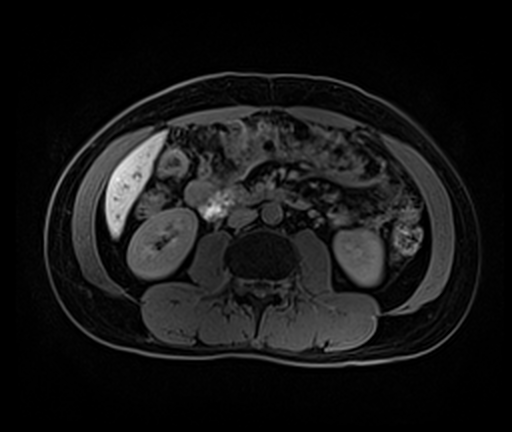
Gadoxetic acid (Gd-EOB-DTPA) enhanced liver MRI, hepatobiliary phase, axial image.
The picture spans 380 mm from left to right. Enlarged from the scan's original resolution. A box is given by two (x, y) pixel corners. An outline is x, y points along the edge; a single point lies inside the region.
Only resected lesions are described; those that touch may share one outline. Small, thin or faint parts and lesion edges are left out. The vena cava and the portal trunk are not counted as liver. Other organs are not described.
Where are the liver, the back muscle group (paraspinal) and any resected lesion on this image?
The liver is seen at outline (156, 134) (163, 134) (161, 147) (151, 162) (145, 183) (133, 198) (123, 218) (121, 231) (114, 235) (106, 219) (106, 194) (110, 178) (124, 158). The right back muscle group (paraspinal) is seen at outline (148, 300) (167, 300) (178, 304) (211, 300) (226, 316) (233, 316) (238, 308) (245, 308) (253, 322) (253, 335) (231, 343) (206, 343) (197, 337) (193, 343) (164, 343) (146, 327) (142, 319) (142, 304). The left back muscle group (paraspinal) occupies outline (300, 304) (371, 316) (375, 320) (375, 329) (363, 343) (353, 347) (324, 349) (317, 343) (305, 347) (272, 345) (264, 331) (266, 314) (274, 308) (282, 314) (287, 314).